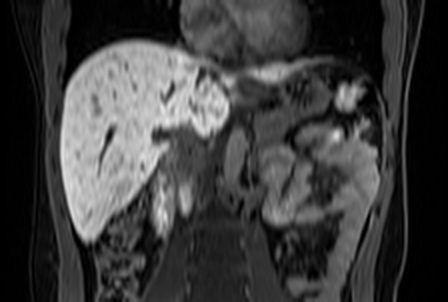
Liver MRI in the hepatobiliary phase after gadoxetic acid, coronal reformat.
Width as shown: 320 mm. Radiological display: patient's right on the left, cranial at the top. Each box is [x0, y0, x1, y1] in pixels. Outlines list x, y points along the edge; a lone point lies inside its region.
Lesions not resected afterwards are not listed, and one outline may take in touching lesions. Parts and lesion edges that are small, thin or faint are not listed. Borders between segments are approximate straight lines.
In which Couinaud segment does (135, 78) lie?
Couinaud segment VIII.
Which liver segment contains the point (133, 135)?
Couinaud segment V.
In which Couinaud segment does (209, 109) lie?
Couinaud segment I.
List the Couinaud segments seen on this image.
Couinaud segments I, II, V, VI and VIII.
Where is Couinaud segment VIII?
[64, 38, 197, 117].
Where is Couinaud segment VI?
Outline 64,117 76,117 79,124 87,130 110,138 123,152 133,183 137,185 129,200 114,209 105,219 99,233 87,242 72,221 62,179 60,139.